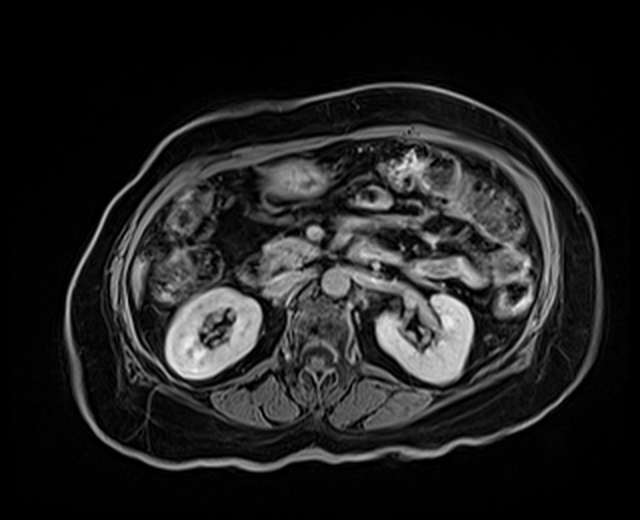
Hepatobiliary-phase MRI of the liver with Gd-EOB-DTPA, axial image.
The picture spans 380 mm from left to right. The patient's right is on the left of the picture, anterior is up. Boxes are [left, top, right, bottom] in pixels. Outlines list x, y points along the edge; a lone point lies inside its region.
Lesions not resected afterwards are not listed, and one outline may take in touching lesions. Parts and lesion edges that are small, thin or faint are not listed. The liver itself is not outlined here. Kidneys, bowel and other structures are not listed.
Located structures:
- Right back muscle group (paraspinal): [210, 378, 311, 427]
- Left back muscle group (paraspinal): [324, 380, 429, 429]